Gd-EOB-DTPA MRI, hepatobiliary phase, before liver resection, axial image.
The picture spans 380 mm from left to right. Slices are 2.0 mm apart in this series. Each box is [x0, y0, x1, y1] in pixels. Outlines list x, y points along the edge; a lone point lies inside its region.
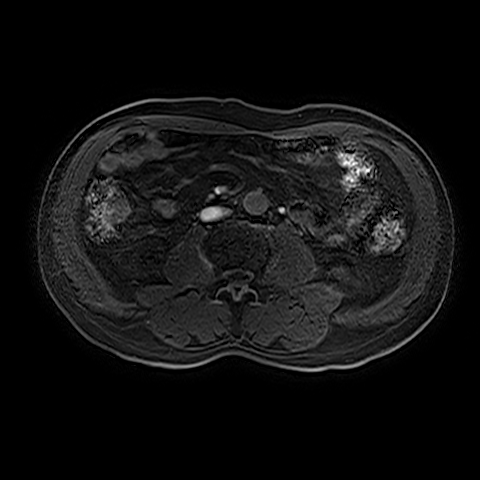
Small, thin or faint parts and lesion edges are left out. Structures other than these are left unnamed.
{"right paraspinal muscle group (erector spinae)": "[149, 291, 234, 344]", "left paraspinal muscle group (erector spinae)": "[243, 297, 325, 350]"}